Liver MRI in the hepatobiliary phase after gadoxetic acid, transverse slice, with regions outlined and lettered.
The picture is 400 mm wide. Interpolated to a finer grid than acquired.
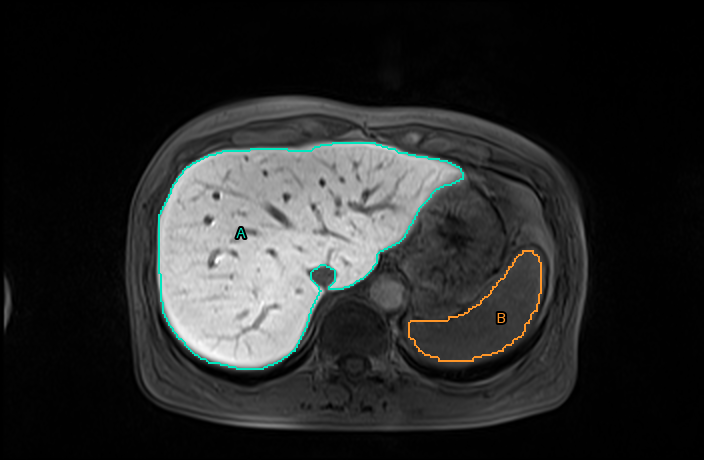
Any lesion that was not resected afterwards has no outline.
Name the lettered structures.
A: liver
B: spleen